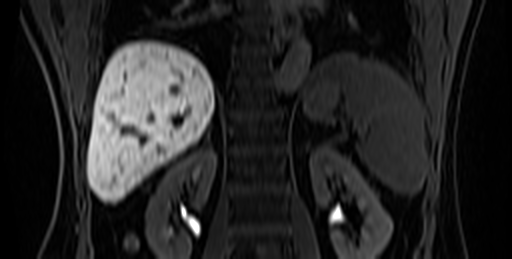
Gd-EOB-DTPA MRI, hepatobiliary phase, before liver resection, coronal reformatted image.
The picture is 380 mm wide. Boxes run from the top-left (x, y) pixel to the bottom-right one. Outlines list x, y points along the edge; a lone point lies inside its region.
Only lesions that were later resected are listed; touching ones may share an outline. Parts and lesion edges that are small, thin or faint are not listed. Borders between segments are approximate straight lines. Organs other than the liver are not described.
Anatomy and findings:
- Segment 6: (125, 147)
- Segment 7: (145, 76)
This slice passes through no resected lesion.